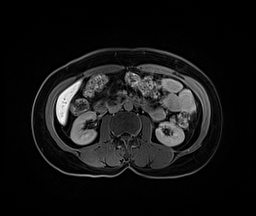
Liver MRI in the hepatobiliary phase after gadoxetic acid, transverse slice.
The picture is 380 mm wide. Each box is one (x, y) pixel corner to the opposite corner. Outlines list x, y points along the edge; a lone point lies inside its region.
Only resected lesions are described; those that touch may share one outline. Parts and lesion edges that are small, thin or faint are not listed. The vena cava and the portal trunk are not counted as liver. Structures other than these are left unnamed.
{"liver": "outline 77,82 79,82 79,85 67,104 65,121 64,123 61,123 59,121 56,113 56,106 57,105 58,98 66,89", "right paraspinal muscle group": "(82, 146) to (124, 166)", "left paraspinal muscle group": "(131, 146) to (173, 167)"}